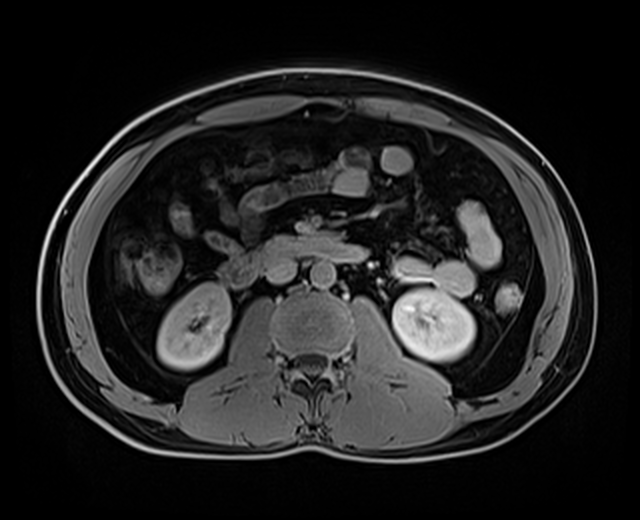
Gd-EOB-DTPA MRI, hepatobiliary phase, before liver resection, axial image.
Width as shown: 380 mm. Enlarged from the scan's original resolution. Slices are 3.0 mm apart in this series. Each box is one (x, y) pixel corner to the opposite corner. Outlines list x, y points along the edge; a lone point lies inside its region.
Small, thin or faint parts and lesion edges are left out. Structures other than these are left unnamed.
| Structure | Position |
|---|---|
| right back muscle group (paraspinal) | outline 262,384 273,384 307,402 307,417 295,428 293,437 269,443 218,441 188,431 180,421 180,410 194,400 233,394 |
| left back muscle group (paraspinal) | outline 360,380 381,382 392,390 415,388 433,394 451,406 451,421 439,435 407,445 370,447 338,443 320,415 320,400 324,394 345,390 |